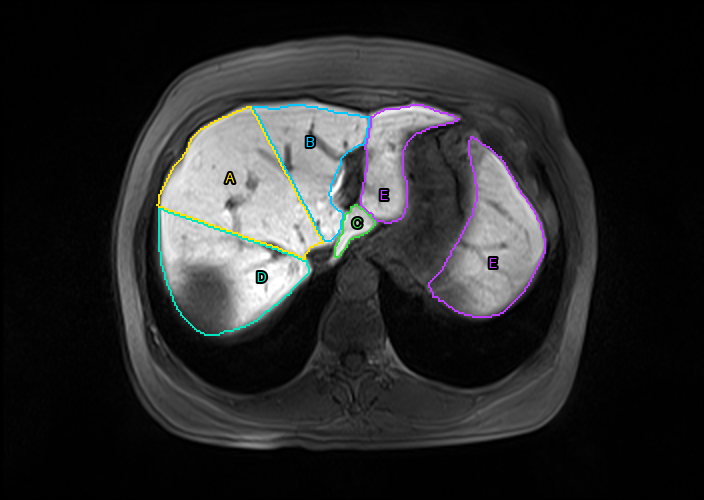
Liver MRI in the hepatobiliary phase after gadoxetic acid, axial slice, with lettered outlines.
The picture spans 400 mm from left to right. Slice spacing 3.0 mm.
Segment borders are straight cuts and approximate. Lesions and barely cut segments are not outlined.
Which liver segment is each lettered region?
A: Couinaud segment VIII
B: Couinaud segment IV
C: Couinaud segment I
D: Couinaud segment VII
E: Couinaud segment III